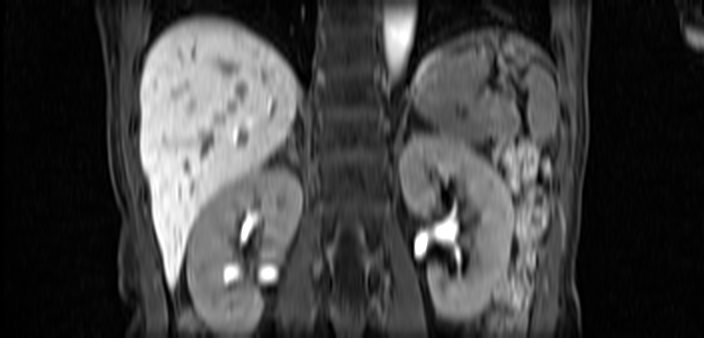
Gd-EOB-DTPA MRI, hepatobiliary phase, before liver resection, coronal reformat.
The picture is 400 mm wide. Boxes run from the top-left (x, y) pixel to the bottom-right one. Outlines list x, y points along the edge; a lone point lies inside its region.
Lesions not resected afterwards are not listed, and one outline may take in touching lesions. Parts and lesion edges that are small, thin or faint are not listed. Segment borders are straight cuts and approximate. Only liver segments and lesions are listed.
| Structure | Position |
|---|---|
| segment V | outline 140,153 219,154 219,189 207,196 189,228 175,289 168,289 162,249 152,220 150,180 140,162 |
| segment VI | outline 221,153 268,153 269,157 265,159 264,168 253,168 250,173 237,173 234,179 224,179 220,189 |
| segment VII | outline 219,26 244,26 247,32 256,32 293,70 297,98 289,135 270,153 218,152 |
| segment VIII | outline 198,11 213,11 215,16 231,22 231,25 217,27 217,152 140,152 140,80 150,48 163,32 170,32 181,21 194,21 |